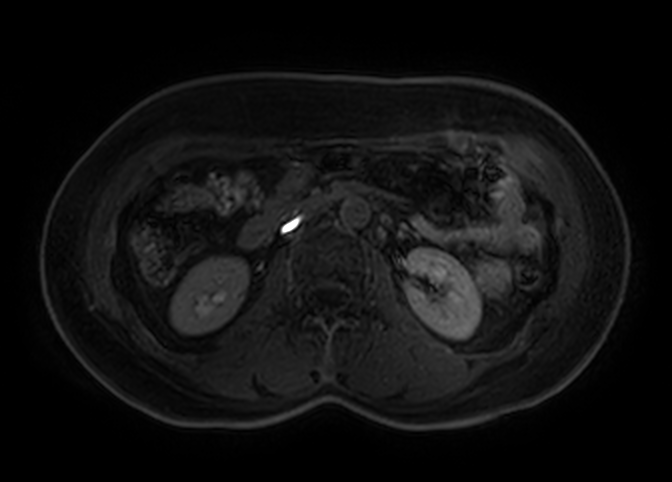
Liver MRI in the hepatobiliary phase after gadoxetic acid, transverse slice.
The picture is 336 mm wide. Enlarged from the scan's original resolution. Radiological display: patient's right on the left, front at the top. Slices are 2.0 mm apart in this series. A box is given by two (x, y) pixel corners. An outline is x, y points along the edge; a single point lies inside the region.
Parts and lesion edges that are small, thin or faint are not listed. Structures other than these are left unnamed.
{"right paraspinal muscle group": "outline (266, 336) (289, 336) (311, 342) (315, 348) (315, 367) (311, 372) (315, 385) (309, 391) (295, 397) (272, 395) (256, 379) (253, 383) (259, 401) (248, 401) (226, 397) (202, 379) (204, 366) (221, 360) (242, 344)", "left paraspinal muscle group": "outline (368, 336) (397, 336) (410, 344) (457, 354) (465, 360) (465, 381) (459, 389) (429, 399) (404, 399) (412, 389) (409, 385) (395, 397) (368, 397) (348, 369) (352, 352)"}